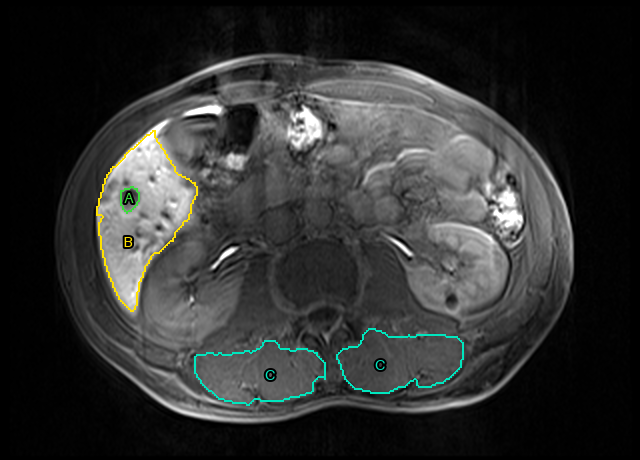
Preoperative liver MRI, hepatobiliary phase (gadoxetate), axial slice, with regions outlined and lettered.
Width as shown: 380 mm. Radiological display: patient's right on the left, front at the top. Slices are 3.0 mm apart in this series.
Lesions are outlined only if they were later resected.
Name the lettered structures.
A: hepatic lesion (later resected)
B: liver
C: back muscle group (paraspinal)